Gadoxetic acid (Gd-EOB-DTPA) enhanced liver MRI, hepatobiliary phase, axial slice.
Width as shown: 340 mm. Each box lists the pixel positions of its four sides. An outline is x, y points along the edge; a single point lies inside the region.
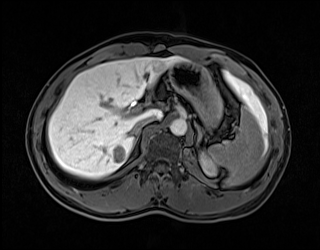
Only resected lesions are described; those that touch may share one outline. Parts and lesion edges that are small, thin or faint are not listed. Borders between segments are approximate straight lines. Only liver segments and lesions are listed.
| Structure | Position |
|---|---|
| S1 | outline (150, 109) (158, 109) (159, 110) (160, 110) (162, 115) (160, 117) (149, 116) (148, 117) (145, 117) (144, 118) (139, 119) (138, 120) (136, 120) (135, 119) (136, 117) (139, 116) (141, 114) (144, 113) (146, 111) (147, 111) |
| S3 | outline (172, 56) (179, 56) (184, 59) (167, 67) (164, 70) (158, 74) (156, 79) (153, 82) (149, 82) (148, 81) (150, 74) (148, 72) (147, 57) (167, 58) and outline (225, 73) (241, 81) (250, 88) (265, 114) (265, 130) (257, 119) (251, 107) (231, 84) |
| S4 | outline (137, 57) (146, 57) (147, 71) (143, 76) (145, 86) (138, 98) (125, 104) (98, 66) (107, 62) |
| S7 | outline (119, 128) (130, 128) (127, 131) (131, 137) (131, 144) (127, 154) (124, 160) (114, 170) (96, 177) (78, 174) (62, 166) (55, 157) (49, 136) (49, 134) (56, 133) |
| S8 | outline (97, 66) (125, 105) (116, 110) (117, 114) (124, 120) (134, 119) (135, 122) (130, 127) (49, 133) (51, 119) (73, 80) (79, 74) |
| focal liver lesion 1 | outline (116, 145) (121, 145) (125, 149) (125, 157) (121, 163) (115, 163) (113, 161) (112, 149); in S7; longest diameter 21 mm here; darker than the surrounding parenchyma |
| focal liver lesion 2 | outline (157, 59) (164, 61) (166, 64) (166, 67) (164, 69) (163, 69) (160, 72) (155, 73) (152, 70) (152, 63); measuring 17 mm on this slice |